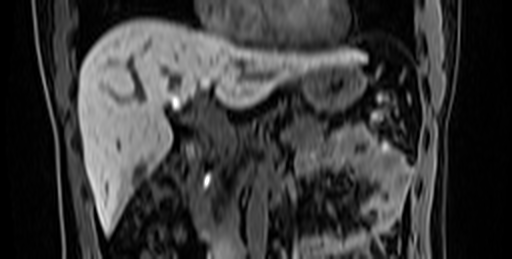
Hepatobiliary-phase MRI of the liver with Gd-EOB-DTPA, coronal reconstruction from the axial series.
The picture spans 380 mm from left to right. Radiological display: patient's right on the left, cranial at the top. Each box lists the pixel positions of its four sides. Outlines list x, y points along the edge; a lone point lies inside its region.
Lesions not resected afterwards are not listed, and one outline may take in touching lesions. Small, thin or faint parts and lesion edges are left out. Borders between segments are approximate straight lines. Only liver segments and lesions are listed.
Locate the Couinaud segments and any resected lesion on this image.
Segment II lies at left=216, top=45, right=367, bottom=84. Segment III: left=216, top=85, right=275, bottom=108. Segment IV: left=178, top=25, right=227, bottom=96. Segment V: left=78, top=105, right=171, bottom=234. Segment VIII lies at left=78, top=16, right=181, bottom=105. The hepatic lesion lies at left=132, top=162, right=147, bottom=185, in segment V, longest diameter 19 mm here, hypointense to the surrounding liver.